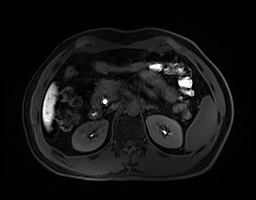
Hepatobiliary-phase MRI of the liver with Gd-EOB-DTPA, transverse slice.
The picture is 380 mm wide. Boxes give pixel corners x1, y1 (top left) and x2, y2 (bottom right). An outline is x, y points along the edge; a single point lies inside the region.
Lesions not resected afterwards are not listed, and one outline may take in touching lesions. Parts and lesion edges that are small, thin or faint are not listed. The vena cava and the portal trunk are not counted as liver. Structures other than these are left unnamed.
On this slice:
- Liver: x1=43 y1=84 x2=55 y2=127
- Spleen: x1=186 y1=96 x2=214 y2=150
- Right paraspinal muscle group (erector spinae): x1=70 y1=151 x2=129 y2=173
- Left paraspinal muscle group (erector spinae): x1=133 y1=151 x2=190 y2=173